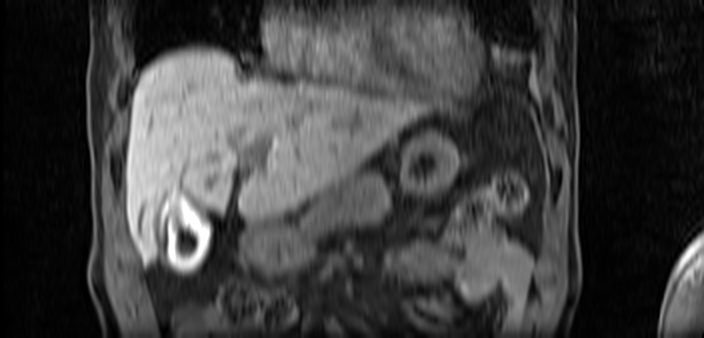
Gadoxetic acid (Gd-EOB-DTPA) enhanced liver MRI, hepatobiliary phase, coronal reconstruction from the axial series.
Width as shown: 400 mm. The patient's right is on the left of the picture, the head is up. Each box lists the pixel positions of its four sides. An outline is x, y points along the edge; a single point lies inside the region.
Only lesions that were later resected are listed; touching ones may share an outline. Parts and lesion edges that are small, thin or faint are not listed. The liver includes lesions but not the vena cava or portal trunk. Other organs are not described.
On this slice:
- Liver: outline (184, 48) (223, 48) (247, 85) (329, 85) (345, 95) (416, 100) (429, 109) (361, 157) (350, 173) (293, 205) (286, 216) (246, 220) (238, 196) (248, 173) (237, 175) (228, 205) (199, 205) (188, 189) (167, 189) (153, 217) (153, 230) (159, 233) (155, 262) (145, 268) (128, 230) (128, 117) (134, 85) (146, 64)